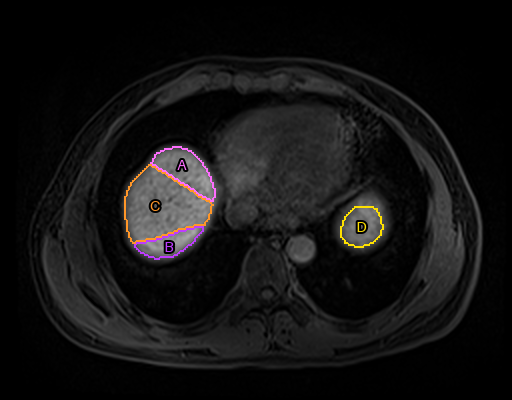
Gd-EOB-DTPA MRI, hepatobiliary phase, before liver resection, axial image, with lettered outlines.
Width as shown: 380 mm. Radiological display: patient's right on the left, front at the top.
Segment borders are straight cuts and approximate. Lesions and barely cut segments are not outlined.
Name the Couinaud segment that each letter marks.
A: segment 4
B: segment 7
C: segment 8
D: segment 2